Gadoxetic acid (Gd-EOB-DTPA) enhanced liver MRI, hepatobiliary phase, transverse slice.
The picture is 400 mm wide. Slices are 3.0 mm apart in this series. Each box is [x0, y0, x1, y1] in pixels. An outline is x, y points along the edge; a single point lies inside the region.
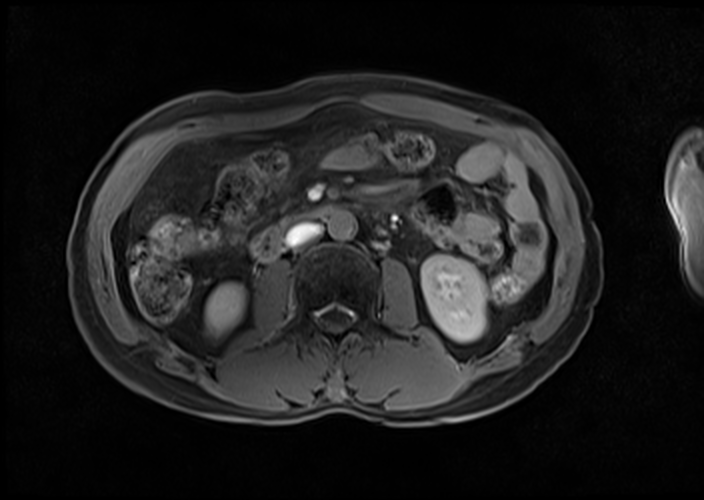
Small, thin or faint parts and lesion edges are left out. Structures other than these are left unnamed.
Right paraspinal muscle group: [214, 346, 325, 405]. Left paraspinal muscle group: [342, 344, 457, 409].